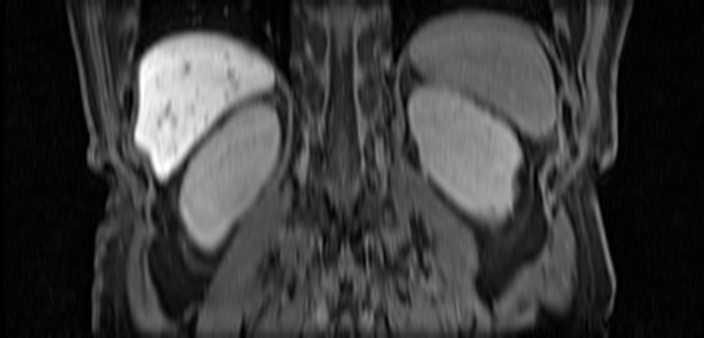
Liver MRI in the hepatobiliary phase after gadoxetic acid, coronal reformat.
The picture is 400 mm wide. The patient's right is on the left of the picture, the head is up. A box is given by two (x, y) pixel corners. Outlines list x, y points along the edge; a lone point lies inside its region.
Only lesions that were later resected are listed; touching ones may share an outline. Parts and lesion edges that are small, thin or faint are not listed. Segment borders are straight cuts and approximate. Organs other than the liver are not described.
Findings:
- Segment VI: outline (136, 121) (212, 121) (213, 125) (197, 138) (185, 157) (179, 159) (173, 172) (166, 179) (159, 179) (152, 167) (152, 154) (143, 152) (134, 141)
- Segment VII: outline (187, 32) (214, 32) (247, 48) (273, 70) (271, 88) (253, 94) (242, 105) (231, 105) (214, 121) (136, 120) (144, 54) (155, 42) (184, 37)